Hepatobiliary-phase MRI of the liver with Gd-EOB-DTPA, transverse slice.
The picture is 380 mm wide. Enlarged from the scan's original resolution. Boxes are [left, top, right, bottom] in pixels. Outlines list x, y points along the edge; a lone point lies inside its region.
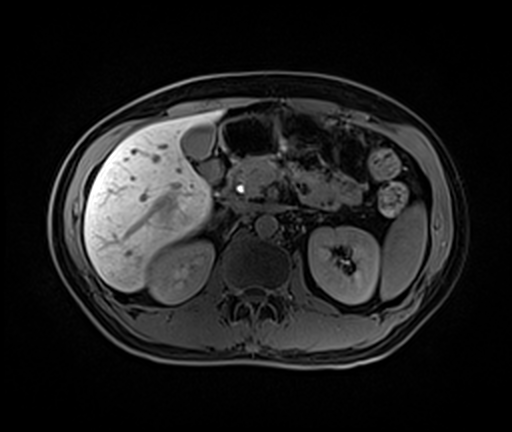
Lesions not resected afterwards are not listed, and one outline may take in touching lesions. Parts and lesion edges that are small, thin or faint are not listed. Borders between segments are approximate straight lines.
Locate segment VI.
[84, 198, 207, 291].
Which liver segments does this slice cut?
Segments IV, V and VI.
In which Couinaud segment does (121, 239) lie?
Segment VI.